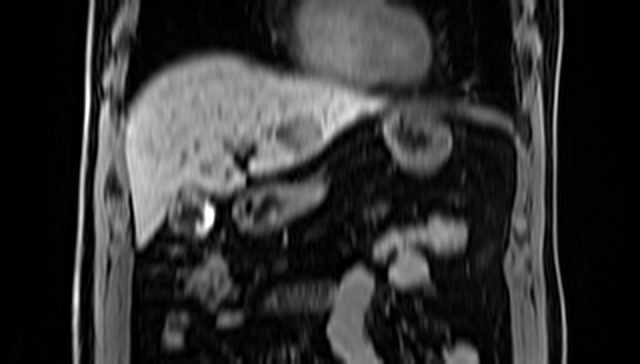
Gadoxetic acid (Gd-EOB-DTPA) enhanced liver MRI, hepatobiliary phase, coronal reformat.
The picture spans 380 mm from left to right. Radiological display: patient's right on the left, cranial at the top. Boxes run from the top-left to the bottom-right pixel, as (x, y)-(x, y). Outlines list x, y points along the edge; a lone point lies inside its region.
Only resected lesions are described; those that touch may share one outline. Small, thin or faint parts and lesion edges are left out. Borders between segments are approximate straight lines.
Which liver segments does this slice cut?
S2, S3, S4, S5 and S8.
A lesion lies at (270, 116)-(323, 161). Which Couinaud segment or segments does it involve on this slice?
S2 with extension into S3.
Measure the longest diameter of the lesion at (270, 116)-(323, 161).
About 36 mm.
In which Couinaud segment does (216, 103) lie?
S4.
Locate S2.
Outline (284, 76) (352, 86) (355, 91) (380, 96) (383, 104) (380, 110) (357, 115) (324, 146) (257, 146) (272, 125).
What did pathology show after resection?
Hepatocellular carcinoma.